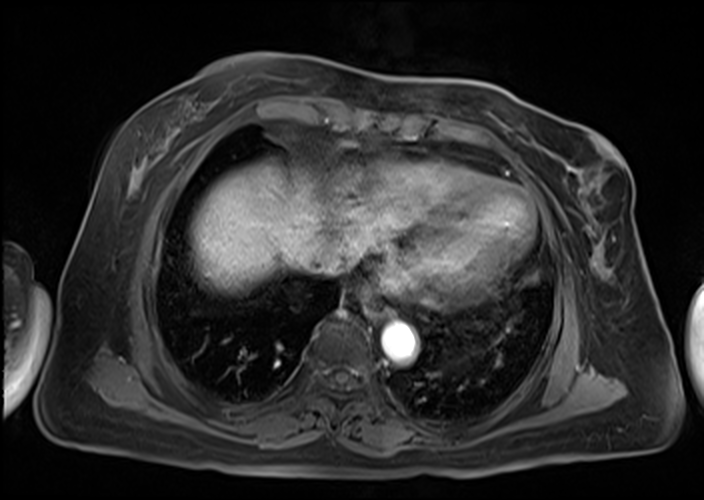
Gd-EOB-DTPA MRI, hepatobiliary phase, before liver resection, transverse slice.
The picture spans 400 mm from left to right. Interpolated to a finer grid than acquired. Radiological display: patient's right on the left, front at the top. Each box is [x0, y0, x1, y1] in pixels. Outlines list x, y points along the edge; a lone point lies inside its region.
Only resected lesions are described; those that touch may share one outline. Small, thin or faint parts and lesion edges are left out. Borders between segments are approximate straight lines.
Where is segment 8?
Outline 230,178 317,247 297,259 276,257 259,271 243,277 228,279 214,275 200,251 198,230 206,206.
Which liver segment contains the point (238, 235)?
Segment 8.
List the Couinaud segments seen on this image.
Segments 4 and 8.